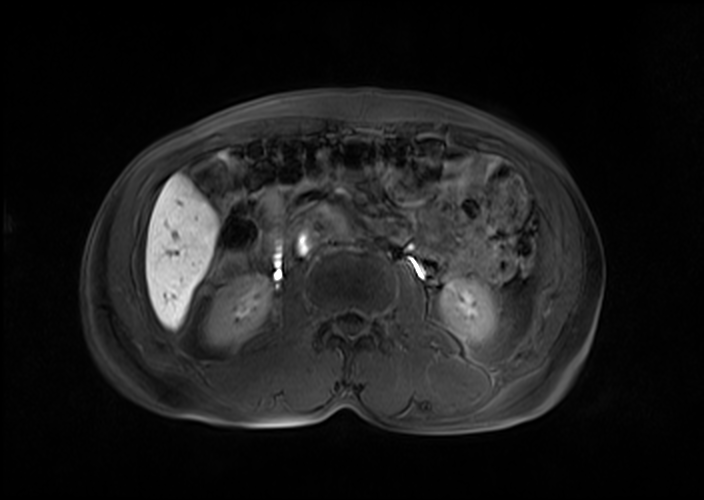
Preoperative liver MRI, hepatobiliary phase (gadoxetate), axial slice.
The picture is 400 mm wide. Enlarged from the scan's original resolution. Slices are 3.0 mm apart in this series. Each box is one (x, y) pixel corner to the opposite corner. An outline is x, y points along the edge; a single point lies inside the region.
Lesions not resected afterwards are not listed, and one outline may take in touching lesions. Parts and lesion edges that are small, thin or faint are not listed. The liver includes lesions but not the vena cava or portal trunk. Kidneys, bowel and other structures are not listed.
{"liver": "outline 176,172 181,172 203,192 219,216 221,227 213,242 207,273 195,284 181,321 177,327 164,327 150,301 146,240 156,198", "right back muscle group (paraspinal)": "outline 280,344 303,344 310,352 337,352 337,387 332,381 325,397 313,407 292,409 284,405 279,393 272,393 267,405 246,407 226,399 210,385 208,370 212,366 249,358 250,354", "left back muscle group (paraspinal)": "outline 414,348 438,360 473,362 485,376 485,391 469,405 451,411 432,411 425,403 415,407 406,403 391,413 368,407 360,399 360,386 348,383 348,360 362,352 387,356"}
No resected lesion lies on this slice.